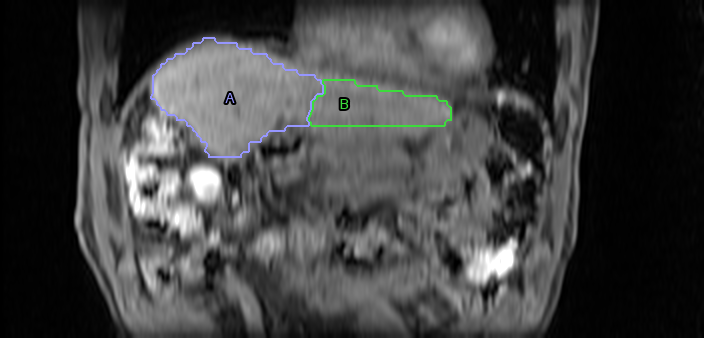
Gd-EOB-DTPA MRI, hepatobiliary phase, before liver resection, coronal reformatted image, with lettered outlines.
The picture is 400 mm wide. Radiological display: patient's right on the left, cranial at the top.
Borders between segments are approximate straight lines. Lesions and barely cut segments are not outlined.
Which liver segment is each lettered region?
A: segment IV
B: segment II